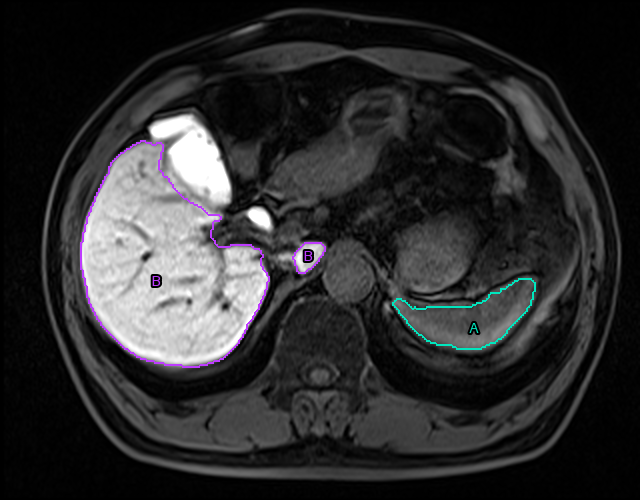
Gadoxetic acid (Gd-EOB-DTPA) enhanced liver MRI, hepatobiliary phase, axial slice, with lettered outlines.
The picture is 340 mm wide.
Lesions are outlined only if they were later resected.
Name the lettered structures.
A: spleen
B: liver